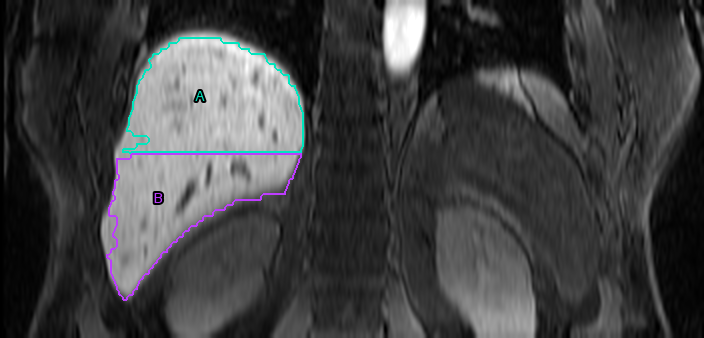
Liver MRI in the hepatobiliary phase after gadoxetic acid, coronal reformatted image, with lettered outlines.
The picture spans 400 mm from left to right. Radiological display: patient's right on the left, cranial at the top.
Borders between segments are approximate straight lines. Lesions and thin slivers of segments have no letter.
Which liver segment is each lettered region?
A: S7
B: S6